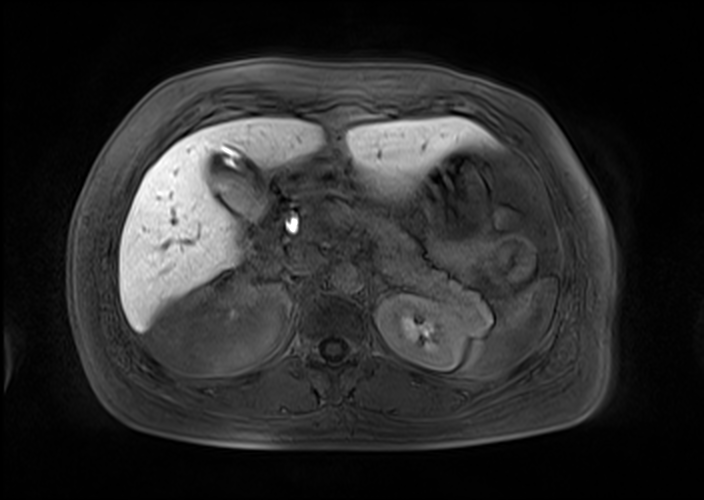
Gadoxetic acid (Gd-EOB-DTPA) enhanced liver MRI, hepatobiliary phase, axial image.
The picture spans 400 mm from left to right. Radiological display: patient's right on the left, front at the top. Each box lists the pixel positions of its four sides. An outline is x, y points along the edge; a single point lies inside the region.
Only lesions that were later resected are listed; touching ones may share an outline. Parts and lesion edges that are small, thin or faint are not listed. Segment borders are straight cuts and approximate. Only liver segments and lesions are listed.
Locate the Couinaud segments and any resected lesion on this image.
Segment III lies at (392, 157). Segment IV lies at (269, 141). Segment V is seen at (171, 191). Segment VI is seen at (167, 273). The focal liver lesion lies at left=142, top=290, right=223, bottom=371, located in segment VI, longest diameter 50 mm here, hypointense relative to the liver.